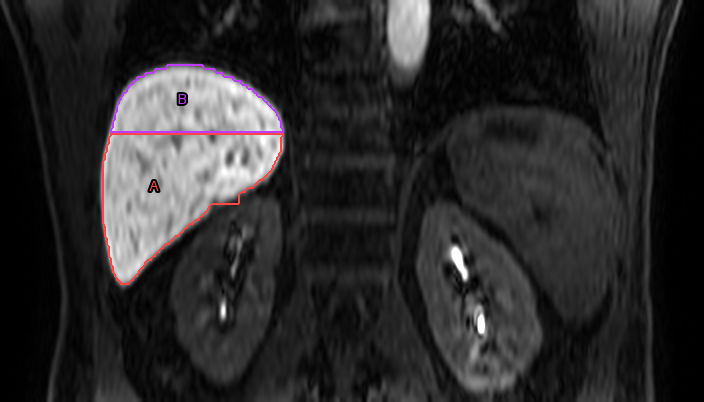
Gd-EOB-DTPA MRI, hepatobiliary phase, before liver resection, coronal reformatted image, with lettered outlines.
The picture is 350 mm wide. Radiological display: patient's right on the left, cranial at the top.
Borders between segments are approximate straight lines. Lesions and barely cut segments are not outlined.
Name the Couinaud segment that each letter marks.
A: segment 6
B: segment 7